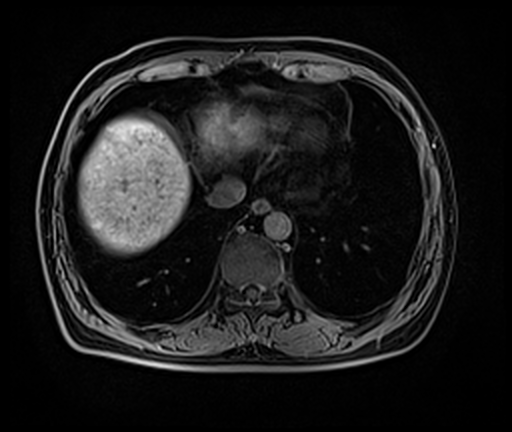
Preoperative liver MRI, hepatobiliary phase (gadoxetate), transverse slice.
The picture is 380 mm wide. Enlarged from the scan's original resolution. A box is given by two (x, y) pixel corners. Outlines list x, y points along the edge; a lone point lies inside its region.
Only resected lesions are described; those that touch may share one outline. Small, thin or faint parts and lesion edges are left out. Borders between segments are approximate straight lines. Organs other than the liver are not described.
Segment II is seen at outline (222, 108) (230, 114) (253, 114) (257, 116) (261, 122) (259, 141) (241, 151) (234, 151) (218, 145) (214, 114). Segment IV is seen at outline (122, 118) (145, 120) (159, 128) (173, 142) (185, 162) (187, 181) (140, 165) (117, 151) (98, 145) (104, 130) (112, 122) and outline (210, 118) (213, 118) (213, 123) (215, 124) (215, 141) (217, 143) (208, 143) (204, 137) (204, 132) (202, 131) (204, 122). Segment VII lies at outline (168, 222) (175, 223) (165, 235) (162, 235) (151, 245) (137, 251) (118, 251) (102, 243) (102, 240) (106, 238) (113, 238) (114, 236) (121, 236) (146, 228) (155, 228). Segment VIII lies at outline (96, 144) (106, 150) (117, 152) (140, 166) (187, 182) (187, 199) (179, 217) (175, 221) (155, 227) (100, 239) (88, 225) (80, 205) (80, 172).
This slice passes through no resected lesion.